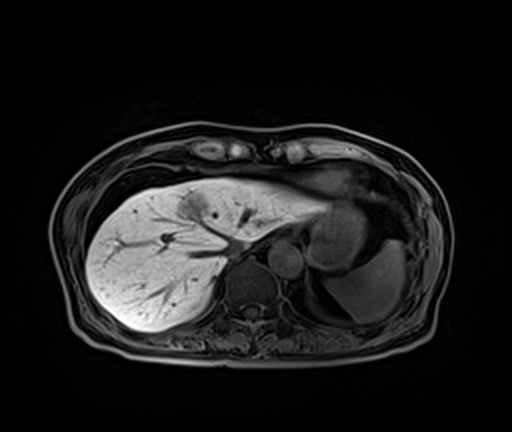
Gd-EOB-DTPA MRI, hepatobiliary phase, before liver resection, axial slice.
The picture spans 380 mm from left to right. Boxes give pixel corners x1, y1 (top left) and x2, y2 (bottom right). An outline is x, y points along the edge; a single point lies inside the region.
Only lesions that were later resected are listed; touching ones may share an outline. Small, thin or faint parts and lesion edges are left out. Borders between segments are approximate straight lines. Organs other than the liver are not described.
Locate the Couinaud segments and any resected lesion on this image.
Segment II is seen at outline 222,178 277,186 298,196 321,202 325,204 325,209 310,213 301,221 278,225 253,241 238,239 234,233. Segment IV lies at outline 206,178 221,178 235,237 226,237 214,231 203,221 176,207 152,189. Segment VII lies at outline 88,254 217,254 225,258 225,263 219,273 211,278 209,297 197,315 159,331 140,331 120,321 96,299 86,275. Segment VIII is seen at outline 144,190 153,190 176,208 221,234 227,242 225,247 215,253 88,253 90,244 104,220 128,198. Lesion: outline 186,192 201,192 209,202 209,213 203,219 188,221 178,215 178,200, located in segment IV, 25 mm across on this slice, hypointense relative to the liver.